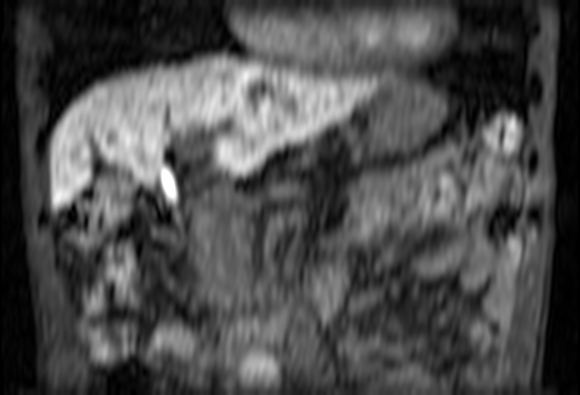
Liver MRI in the hepatobiliary phase after gadoxetic acid, coronal reconstruction from the axial series.
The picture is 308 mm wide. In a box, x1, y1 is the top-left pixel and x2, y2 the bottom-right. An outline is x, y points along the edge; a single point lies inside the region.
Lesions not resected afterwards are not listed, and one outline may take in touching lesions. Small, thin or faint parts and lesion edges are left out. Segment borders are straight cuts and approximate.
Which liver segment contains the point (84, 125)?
Segment VIII (right anterior section, superior).
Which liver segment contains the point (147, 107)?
Segment IV (left medial section).
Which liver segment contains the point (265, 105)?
Segment II (left lateral section, superior).
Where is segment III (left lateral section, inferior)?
x1=214 y1=144 x2=277 y2=170.
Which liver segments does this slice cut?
Segments II, III, IV, V and VIII.
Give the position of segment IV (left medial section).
Outline 195,59 232,59 237,66 235,77 221,93 215,124 165,137 159,176 154,183 137,183 132,170 111,164 98,149 112,103 112,79 120,79 123,72 146,72 149,66 192,66.